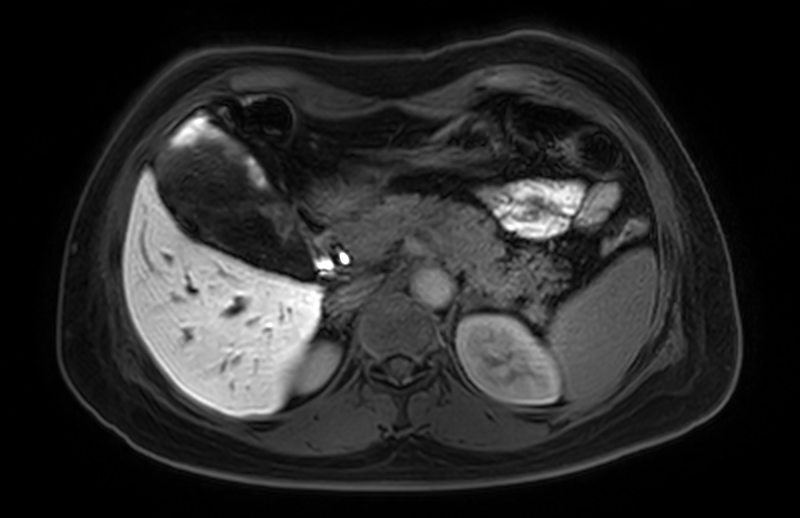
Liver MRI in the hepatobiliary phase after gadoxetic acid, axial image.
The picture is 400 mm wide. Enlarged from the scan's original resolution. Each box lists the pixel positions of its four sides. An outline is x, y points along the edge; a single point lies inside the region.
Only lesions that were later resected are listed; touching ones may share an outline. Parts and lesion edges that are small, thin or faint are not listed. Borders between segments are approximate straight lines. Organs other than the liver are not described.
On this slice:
- S5: (160, 264)
- S6: (234, 355)
No lesion that was later resected is cut by this slice.